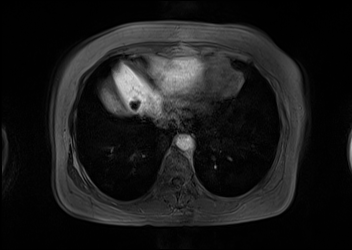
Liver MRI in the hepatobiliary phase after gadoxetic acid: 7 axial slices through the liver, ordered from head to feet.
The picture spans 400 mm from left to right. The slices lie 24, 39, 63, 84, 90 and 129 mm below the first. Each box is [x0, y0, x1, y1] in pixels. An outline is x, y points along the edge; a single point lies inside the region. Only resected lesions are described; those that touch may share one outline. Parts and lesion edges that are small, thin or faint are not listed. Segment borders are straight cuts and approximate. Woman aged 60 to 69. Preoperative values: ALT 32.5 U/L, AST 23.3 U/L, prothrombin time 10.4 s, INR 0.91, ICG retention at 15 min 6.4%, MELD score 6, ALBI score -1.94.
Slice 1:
Cuts segments II, IV and VIII.
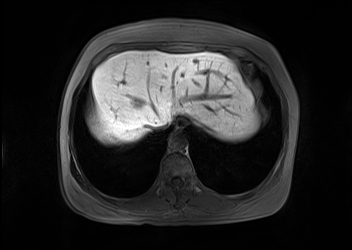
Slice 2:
Cuts segments II, IV, VII and VIII.
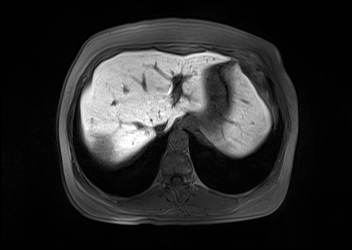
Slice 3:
Cuts segments I, II, IV, VII and VIII. Hepatic lesion at [89, 134, 112, 162], located in segment VII, longest diameter 35 mm here, darker than the surrounding parenchyma.
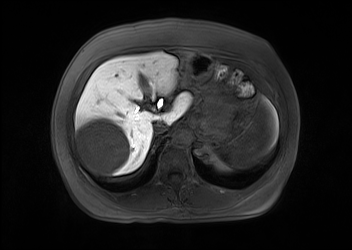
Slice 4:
Cuts segments I, III, IV, V and VI. Hepatic lesion at [75, 117, 129, 175], in segment VI, measuring 69 mm on this slice, hypointense relative to the liver.
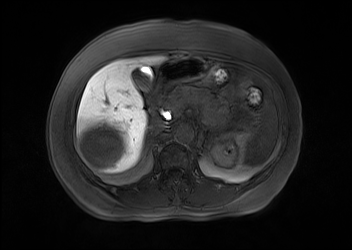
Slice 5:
Cuts segments IV, V and VI. Hepatic lesion at [79, 123, 123, 168], lying in segment VI, longest diameter 53 mm here, darker than the surrounding parenchyma.
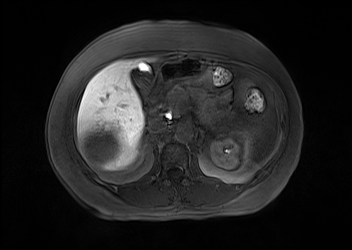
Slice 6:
Cuts segments V and VI. Hepatic lesion at [82, 130, 118, 163], located in segment VI, longest diameter 43 mm here, darker than the surrounding parenchyma.
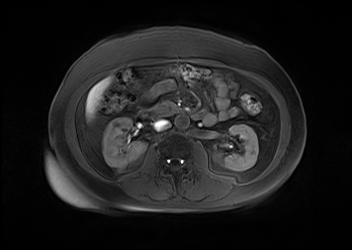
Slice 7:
Cuts the liver.
Impression: hepatic lesion in segment VI with extension into segment VII, up to 69 mm across; later resected. Pathology result on record: hepatocellular carcinoma. Pathology of the surrounding liver: fibrosis or cirrhosis.
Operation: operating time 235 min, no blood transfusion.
No post-hepatectomy liver failure of grade B or C was recorded.